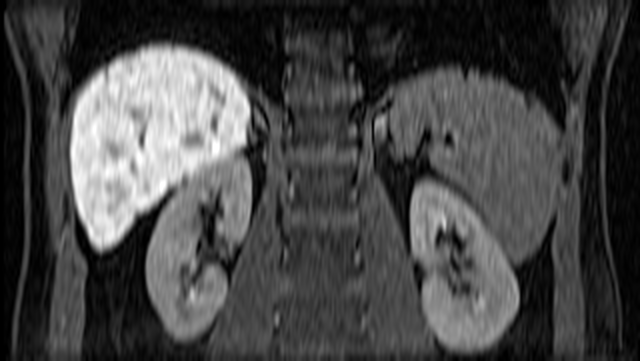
Preoperative liver MRI, hepatobiliary phase (gadoxetate), coronal reformatted image.
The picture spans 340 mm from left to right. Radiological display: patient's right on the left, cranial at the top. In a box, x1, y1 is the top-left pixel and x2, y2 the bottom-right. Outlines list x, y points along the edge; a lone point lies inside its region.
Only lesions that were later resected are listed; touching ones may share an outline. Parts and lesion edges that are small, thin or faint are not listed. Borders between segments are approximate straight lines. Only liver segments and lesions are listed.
Couinaud segment VI occupies outline 72,130 245,130 245,139 230,157 207,163 196,174 185,174 183,179 169,185 150,208 135,215 118,242 112,242 110,247 97,247 88,235 76,201 70,162. Couinaud segment VII occupies outline 141,45 190,45 193,51 214,56 223,68 235,74 247,97 249,117 245,129 72,129 76,102 94,74 108,68 117,56 138,51.
No lesion that was later resected is cut by this slice.